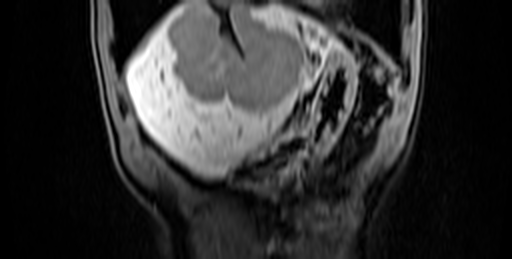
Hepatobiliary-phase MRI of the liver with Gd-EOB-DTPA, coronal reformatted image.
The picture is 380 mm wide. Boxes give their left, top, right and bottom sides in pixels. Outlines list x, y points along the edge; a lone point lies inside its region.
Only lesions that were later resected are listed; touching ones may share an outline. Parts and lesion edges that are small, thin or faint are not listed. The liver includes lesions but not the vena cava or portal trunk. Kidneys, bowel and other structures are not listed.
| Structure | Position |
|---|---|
| liver | left=126, top=0, right=337, bottom=173 |
| liver lesion | left=168, top=0, right=305, bottom=112; 106 mm across on this slice; darker than the surrounding parenchyma |